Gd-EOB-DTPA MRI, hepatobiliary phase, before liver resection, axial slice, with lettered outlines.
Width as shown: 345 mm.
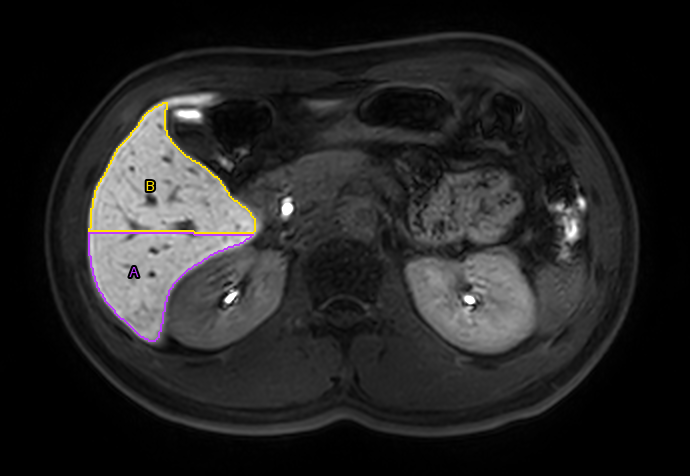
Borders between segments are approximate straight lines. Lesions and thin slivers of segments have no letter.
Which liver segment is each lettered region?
A: segment 6
B: segment 5